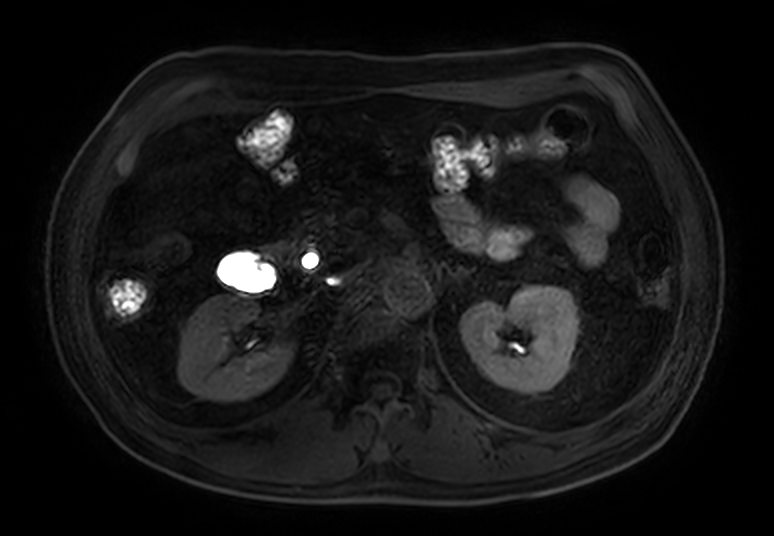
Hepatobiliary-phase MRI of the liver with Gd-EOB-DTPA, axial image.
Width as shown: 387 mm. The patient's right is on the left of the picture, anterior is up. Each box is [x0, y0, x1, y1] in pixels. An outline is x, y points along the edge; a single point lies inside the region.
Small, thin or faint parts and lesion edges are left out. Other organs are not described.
{"right paraspinal muscle group": "outline 314,396 327,396 334,430 343,430 356,418 373,424 371,443 365,451 355,454 353,473 302,481 236,473 208,457 206,452 212,444 243,440 271,428 290,410", "left paraspinal muscle group": "outline 436,392 447,392 472,416 522,444 551,448 555,459 525,473 491,477 418,471 398,455 388,439 388,424 409,416 418,430 427,430 432,421 430,400"}